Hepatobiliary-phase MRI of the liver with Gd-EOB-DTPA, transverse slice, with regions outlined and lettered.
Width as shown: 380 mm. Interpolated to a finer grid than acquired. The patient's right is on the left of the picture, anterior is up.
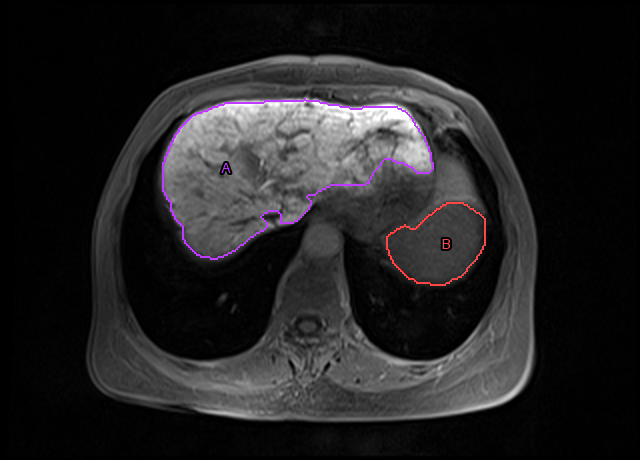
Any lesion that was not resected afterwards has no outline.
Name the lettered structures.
A: liver
B: spleen